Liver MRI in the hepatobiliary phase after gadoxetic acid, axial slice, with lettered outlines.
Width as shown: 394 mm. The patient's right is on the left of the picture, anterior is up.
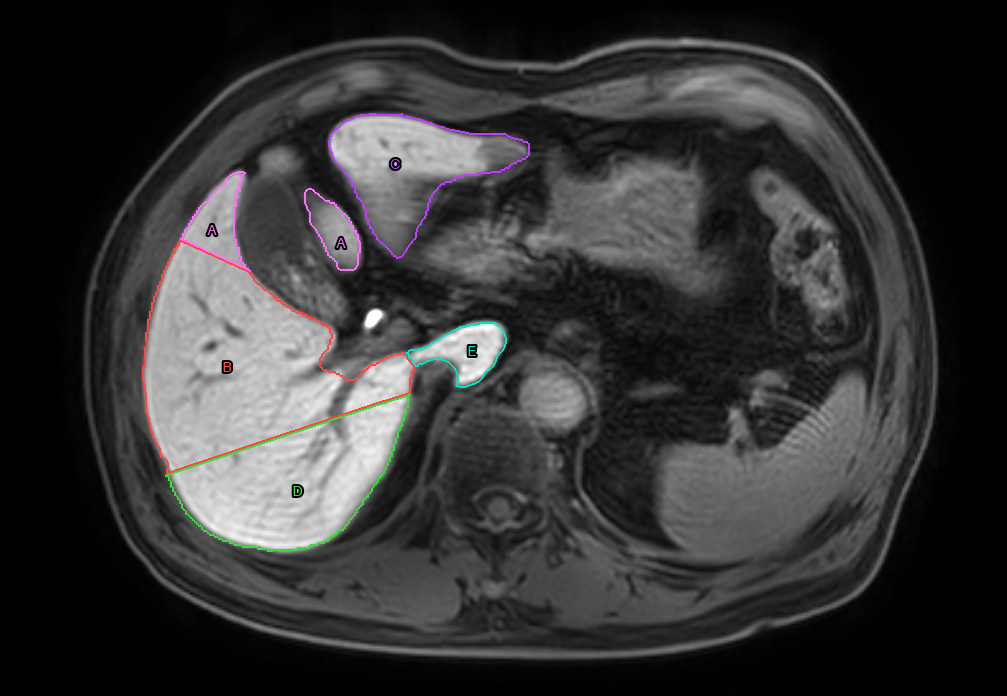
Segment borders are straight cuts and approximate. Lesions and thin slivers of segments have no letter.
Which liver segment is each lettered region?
A: S4
B: S5
C: S3
D: S6
E: S1